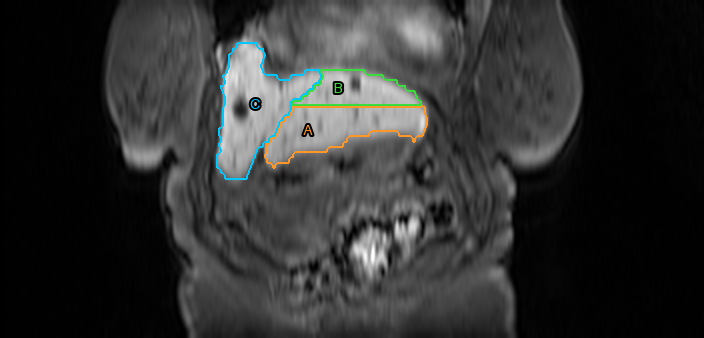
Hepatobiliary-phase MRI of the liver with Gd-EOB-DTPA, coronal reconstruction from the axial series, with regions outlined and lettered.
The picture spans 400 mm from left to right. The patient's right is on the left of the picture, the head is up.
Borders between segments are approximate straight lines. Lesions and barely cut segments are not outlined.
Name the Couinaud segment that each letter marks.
A: segment III
B: segment II
C: segment IV